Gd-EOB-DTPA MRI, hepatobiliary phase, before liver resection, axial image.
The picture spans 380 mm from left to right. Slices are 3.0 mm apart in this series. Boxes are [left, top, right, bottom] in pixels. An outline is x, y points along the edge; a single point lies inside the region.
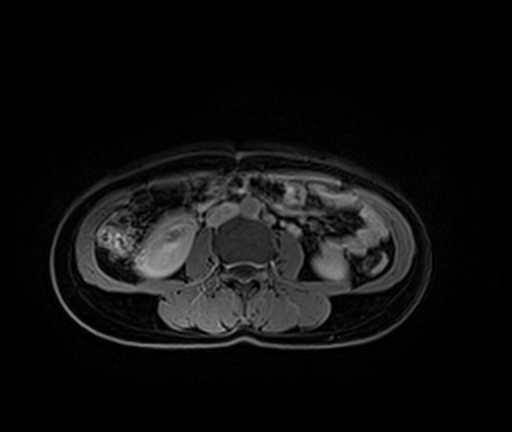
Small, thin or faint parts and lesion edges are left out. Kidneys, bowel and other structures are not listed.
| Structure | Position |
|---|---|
| right paraspinal muscle group | [158, 288, 241, 331] |
| left paraspinal muscle group | [254, 290, 331, 331] |